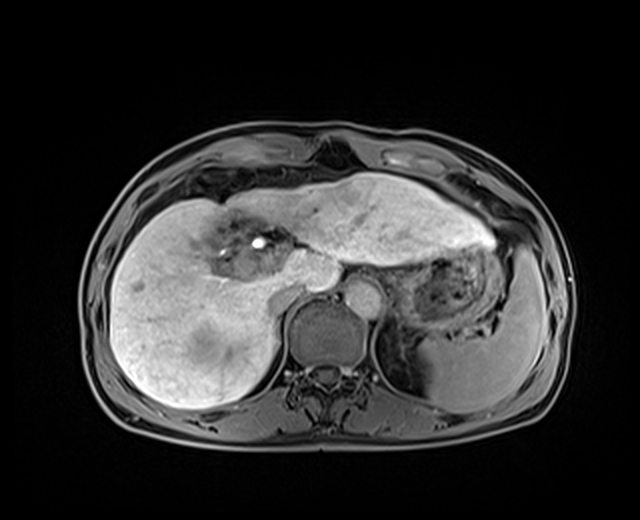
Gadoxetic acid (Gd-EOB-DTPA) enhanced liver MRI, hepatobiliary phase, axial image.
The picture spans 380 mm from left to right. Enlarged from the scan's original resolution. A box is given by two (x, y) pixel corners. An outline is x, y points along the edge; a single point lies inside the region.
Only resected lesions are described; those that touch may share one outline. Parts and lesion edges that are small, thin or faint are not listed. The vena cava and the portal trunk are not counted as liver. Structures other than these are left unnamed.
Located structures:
- Liver: outline (356, 172) (387, 172) (431, 188) (479, 218) (495, 247) (456, 247) (401, 265) (340, 261) (341, 275) (329, 289) (306, 293) (296, 283) (274, 291) (267, 317) (279, 347) (259, 383) (239, 399) (176, 409) (132, 383) (110, 345) (110, 286) (148, 222) (182, 200) (209, 198) (219, 206) (256, 188) (293, 190)
- Spleen: outline (522, 252) (533, 260) (543, 292) (541, 333) (525, 375) (511, 391) (473, 409) (454, 409) (440, 403) (430, 393) (434, 364) (441, 362) (454, 348) (468, 342) (481, 342) (482, 338) (489, 338) (498, 331) (514, 287) (516, 258)
- Focal liver lesion 1: outline (204, 318) (211, 318) (217, 324) (217, 335) (226, 340) (249, 336) (255, 342) (255, 353) (247, 361) (225, 369) (192, 371) (184, 359) (184, 344); longest diameter 44 mm here; darker than the surrounding parenchyma
- Focal liver lesion 2: outline (346, 180) (349, 180) (350, 184) (357, 186) (357, 189) (361, 190) (361, 193) (363, 194) (361, 201) (358, 201) (357, 203) (346, 203) (345, 201) (338, 199) (332, 193) (331, 189) (328, 189) (333, 188) (340, 182) (345, 182); 20 mm across on this slice